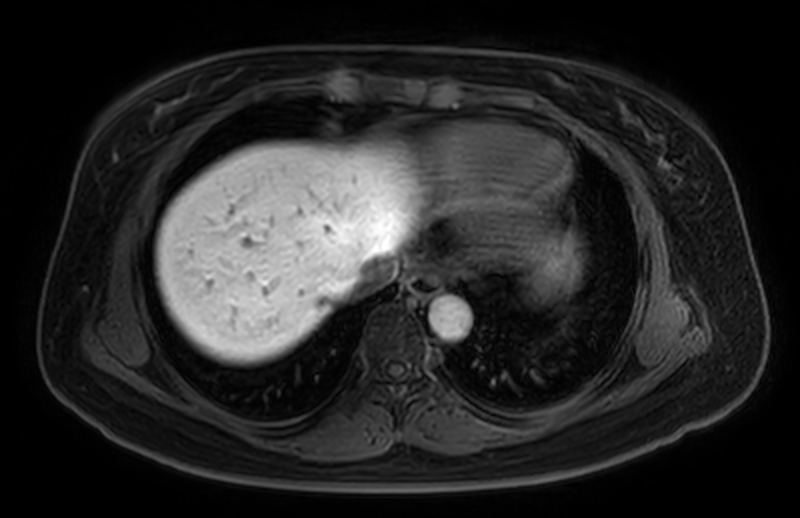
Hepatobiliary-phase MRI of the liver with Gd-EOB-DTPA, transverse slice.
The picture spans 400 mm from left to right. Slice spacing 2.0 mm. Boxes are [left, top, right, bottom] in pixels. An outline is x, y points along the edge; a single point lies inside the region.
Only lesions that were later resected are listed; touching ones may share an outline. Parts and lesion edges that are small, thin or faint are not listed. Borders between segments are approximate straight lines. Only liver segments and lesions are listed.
On this slice:
- Segment II: outline 384,144 401,144 411,154 421,180 421,213 413,231 403,241 378,253 356,150
- Segment IV: outline 264,144 311,144 355,150 377,253 356,269 263,219 192,187 218,162
- Segment VII: outline 308,302 325,302 325,311 317,323 283,351 255,361 224,359 194,341 180,325 226,312
- Segment VIII: outline 190,186 355,268 353,283 325,301 252,307 178,321 160,287 158,238 170,206